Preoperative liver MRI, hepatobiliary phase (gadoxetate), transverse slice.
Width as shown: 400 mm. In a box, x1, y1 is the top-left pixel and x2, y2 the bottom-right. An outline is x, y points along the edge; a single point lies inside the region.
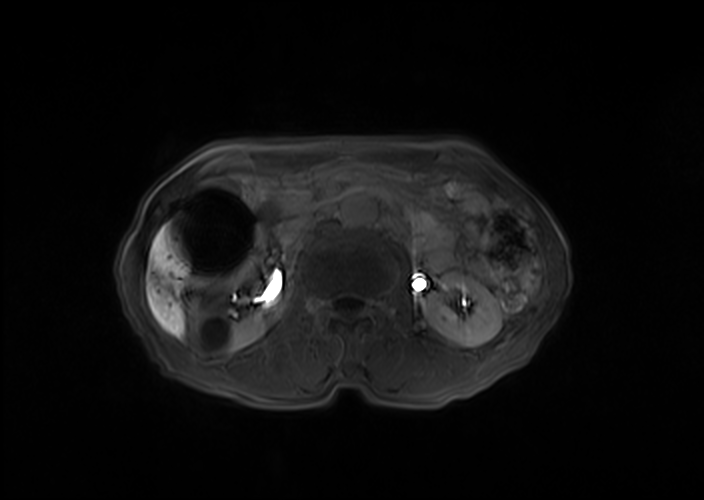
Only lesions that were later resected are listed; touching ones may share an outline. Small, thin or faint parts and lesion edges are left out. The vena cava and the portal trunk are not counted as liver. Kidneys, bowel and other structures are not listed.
The liver lies at x1=146 y1=226 x2=185 y2=339. The right back muscle group (paraspinal) is seen at (289, 365). Left back muscle group (paraspinal): x1=360 y1=338 x2=477 y2=393.